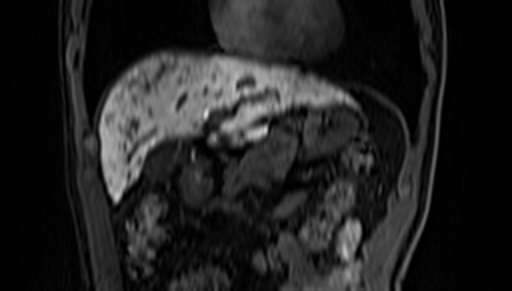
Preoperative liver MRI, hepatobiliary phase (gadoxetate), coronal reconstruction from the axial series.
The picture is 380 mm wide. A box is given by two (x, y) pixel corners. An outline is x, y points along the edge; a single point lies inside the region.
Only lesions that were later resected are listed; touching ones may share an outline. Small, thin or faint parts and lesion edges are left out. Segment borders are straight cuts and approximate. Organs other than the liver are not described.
Segment I: outline (255, 125) (264, 125) (265, 126) (265, 132) (263, 132) (261, 134) (261, 136) (257, 136) (255, 138) (255, 140) (250, 140) (250, 138) (248, 136) (246, 136) (246, 130) (247, 129) (253, 129). Segment II occupies (236, 61)-(355, 116). Segment III: outline (235, 117) (259, 117) (259, 120) (253, 128) (245, 130) (245, 136) (240, 128) (237, 128) (235, 132) (224, 132) (224, 126) (229, 125). Segment IV lies at outline (180, 53) (201, 53) (203, 57) (237, 57) (241, 77) (235, 104) (230, 108) (215, 108) (207, 114) (197, 132) (189, 132) (187, 136) (178, 136) (182, 116). Segment V occupies outline (100, 129) (178, 129) (179, 132) (177, 136) (165, 136) (163, 140) (157, 140) (147, 150) (137, 176) (127, 183) (121, 191) (121, 196) (115, 201) (108, 192) (102, 168). Segment VIII: (100, 49)-(181, 128).